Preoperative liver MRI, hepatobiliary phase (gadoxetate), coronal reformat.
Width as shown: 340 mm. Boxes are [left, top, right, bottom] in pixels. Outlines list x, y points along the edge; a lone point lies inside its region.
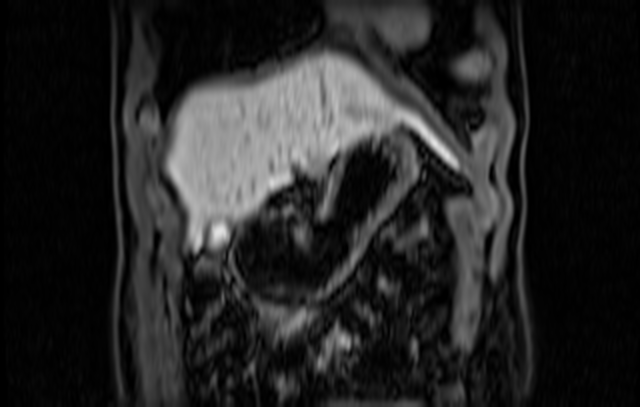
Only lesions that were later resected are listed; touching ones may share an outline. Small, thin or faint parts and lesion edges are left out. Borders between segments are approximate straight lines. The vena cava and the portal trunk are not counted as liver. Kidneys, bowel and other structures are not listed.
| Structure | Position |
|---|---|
| liver | outline 312,57 347,57 425,128 391,123 388,129 377,129 374,135 341,146 325,159 322,180 313,180 295,163 285,185 269,191 250,214 211,214 191,231 190,210 168,168 178,114 190,91 205,90 207,85 256,85 259,79 270,79 273,73 294,68 297,62 310,62 |
| liver lesion | [306, 153, 327, 180]; measuring 16 mm on this slice; hypointense relative to the liver |